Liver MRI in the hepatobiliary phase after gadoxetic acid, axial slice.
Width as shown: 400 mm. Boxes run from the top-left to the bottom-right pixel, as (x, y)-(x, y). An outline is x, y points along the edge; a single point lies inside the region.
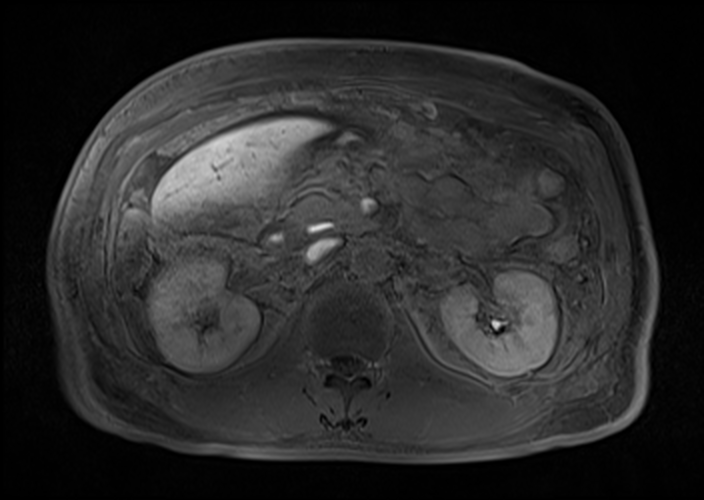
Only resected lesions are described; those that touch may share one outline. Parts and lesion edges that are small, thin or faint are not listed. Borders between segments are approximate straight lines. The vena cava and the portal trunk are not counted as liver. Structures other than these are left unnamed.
The liver is seen at outline (276, 118) (317, 118) (337, 129) (330, 129) (306, 143) (289, 160) (279, 179) (257, 199) (212, 201) (169, 219) (152, 219) (152, 198) (158, 182) (188, 152) (220, 134). Right back muscle group (paraspinal): outline (306, 368) (317, 378) (320, 390) (339, 390) (345, 398) (343, 421) (334, 425) (324, 419) (325, 433) (321, 437) (228, 437) (213, 429) (202, 429) (178, 413) (178, 398) (190, 390) (251, 388) (274, 380) (287, 380). The left back muscle group (paraspinal) is seen at outline (394, 370) (406, 380) (422, 386) (439, 386) (458, 394) (509, 400) (517, 413) (503, 429) (453, 445) (422, 445) (415, 441) (394, 443) (378, 439) (366, 429) (365, 419) (354, 417) (354, 402) (364, 394) (375, 392).
This slice passes through no resected lesion.